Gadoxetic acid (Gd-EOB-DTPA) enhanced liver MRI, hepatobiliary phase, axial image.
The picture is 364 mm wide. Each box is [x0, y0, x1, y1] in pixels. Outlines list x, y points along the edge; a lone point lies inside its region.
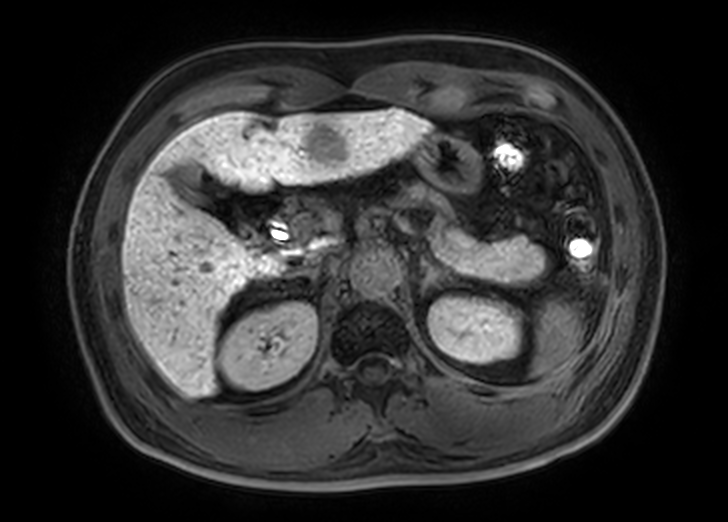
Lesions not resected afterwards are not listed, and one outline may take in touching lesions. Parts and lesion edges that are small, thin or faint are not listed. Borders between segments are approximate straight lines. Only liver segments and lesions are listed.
Segment III: outline 390,108 425,120 429,124 427,131 407,151 373,169 311,183 286,183 270,177 248,119 250,112 281,120 296,114. Segment IV: outline 230,112 247,114 269,174 263,187 228,181 199,161 176,161 166,147 192,126. Segment V is seen at outline 164,148 177,162 163,172 177,199 217,220 256,258 273,258 273,265 137,279 124,277 122,244 130,202 138,182. Segment VI is seen at outline 274,264 273,271 250,275 215,316 211,352 213,389 205,395 188,395 174,385 132,327 124,280. The lesion occupies outline 318,126 329,126 333,128 349,142 351,153 345,161 341,163 324,163 323,161 314,159 308,153 306,146 302,143 302,136 308,130 313,130, in segment III, 26 mm across on this slice, hypointense to the surrounding liver.